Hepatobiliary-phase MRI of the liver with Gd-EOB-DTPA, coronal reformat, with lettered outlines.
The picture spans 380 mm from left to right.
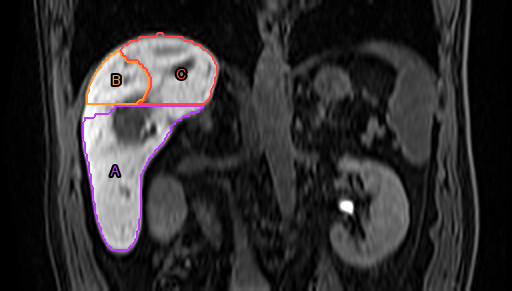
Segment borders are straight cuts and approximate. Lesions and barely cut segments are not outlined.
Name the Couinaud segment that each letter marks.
A: segment VI
B: segment VIII
C: segment VII